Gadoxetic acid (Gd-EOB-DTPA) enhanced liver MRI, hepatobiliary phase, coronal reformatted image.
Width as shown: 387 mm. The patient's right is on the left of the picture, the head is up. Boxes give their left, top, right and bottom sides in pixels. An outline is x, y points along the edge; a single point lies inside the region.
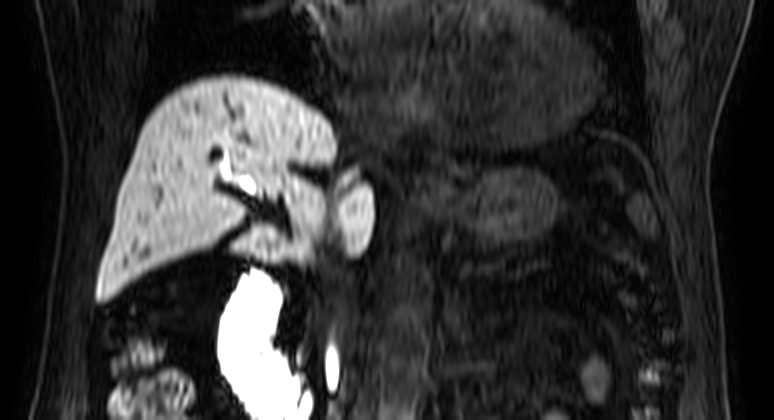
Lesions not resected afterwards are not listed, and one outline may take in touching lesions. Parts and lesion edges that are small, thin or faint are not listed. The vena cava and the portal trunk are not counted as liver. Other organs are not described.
{"liver": "left=96, top=72, right=377, bottom=299", "spleen": "left=630, top=196, right=657, bottom=235"}